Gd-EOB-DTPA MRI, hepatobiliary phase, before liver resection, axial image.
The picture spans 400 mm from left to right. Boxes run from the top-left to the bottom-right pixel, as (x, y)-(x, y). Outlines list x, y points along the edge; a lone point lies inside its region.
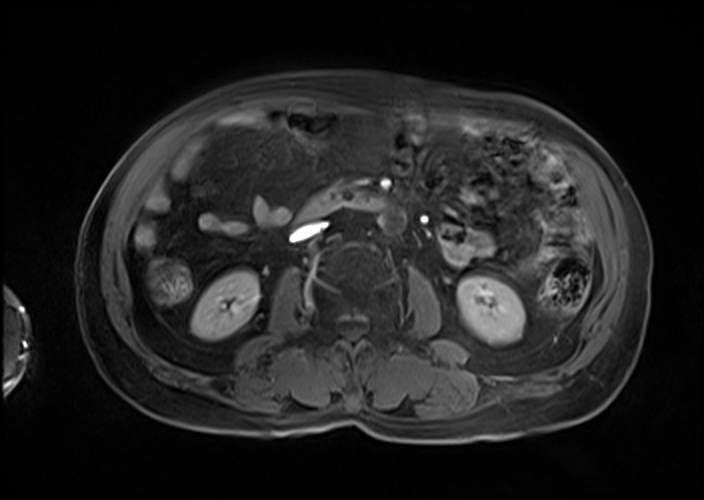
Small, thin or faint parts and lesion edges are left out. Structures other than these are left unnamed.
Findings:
- Right back muscle group (paraspinal): (236, 354)-(345, 409)
- Left back muscle group (paraspinal): (364, 352)-(479, 417)